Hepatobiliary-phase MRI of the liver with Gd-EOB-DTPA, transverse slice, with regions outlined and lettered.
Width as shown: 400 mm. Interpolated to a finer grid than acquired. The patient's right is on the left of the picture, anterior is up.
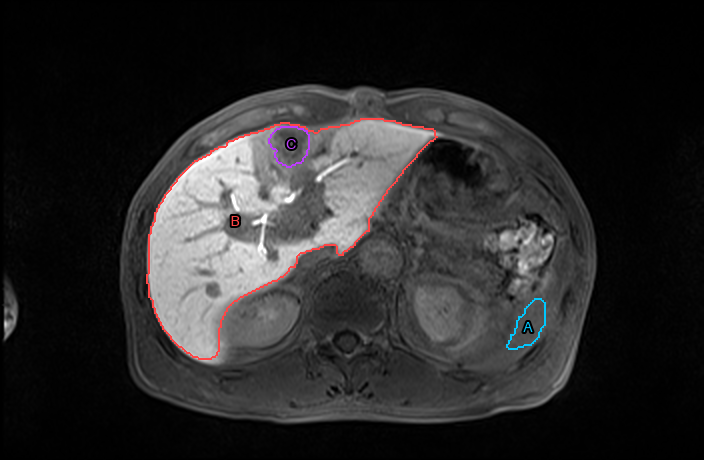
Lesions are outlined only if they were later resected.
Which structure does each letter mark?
A: spleen
B: liver
C: lesion (later resected)